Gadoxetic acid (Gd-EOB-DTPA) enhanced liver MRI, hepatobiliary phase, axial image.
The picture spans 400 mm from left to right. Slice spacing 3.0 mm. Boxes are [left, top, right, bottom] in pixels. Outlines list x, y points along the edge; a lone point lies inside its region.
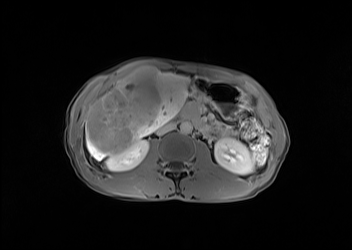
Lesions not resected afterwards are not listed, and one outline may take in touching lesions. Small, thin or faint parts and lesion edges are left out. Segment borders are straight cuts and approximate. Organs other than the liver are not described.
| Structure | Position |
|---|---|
| segment IV | outline 147,66 154,66 156,69 160,70 163,73 173,72 182,76 189,76 189,84 187,87 188,95 177,113 166,124 161,119 130,74 140,67 |
| segment V | outline 129,74 164,124 157,127 154,131 151,131 99,96 |
| segment VI | outline 98,97 152,132 141,137 120,153 107,154 100,161 97,161 95,158 91,156 86,144 85,123 88,120 88,109 |
| focal liver lesion | outline 149,67 157,69 156,74 163,97 162,107 155,122 140,128 134,134 131,145 120,153 99,152 88,139 89,107 129,75 141,68; in segments IV, V and VI; longest diameter 116 mm here; hypointense relative to the liver |